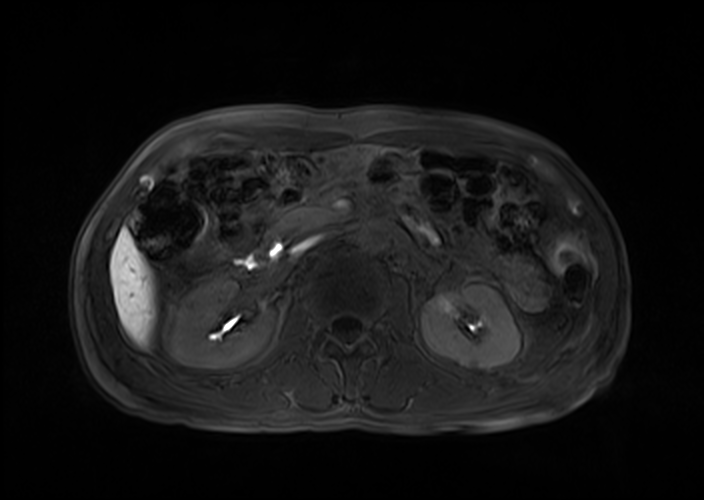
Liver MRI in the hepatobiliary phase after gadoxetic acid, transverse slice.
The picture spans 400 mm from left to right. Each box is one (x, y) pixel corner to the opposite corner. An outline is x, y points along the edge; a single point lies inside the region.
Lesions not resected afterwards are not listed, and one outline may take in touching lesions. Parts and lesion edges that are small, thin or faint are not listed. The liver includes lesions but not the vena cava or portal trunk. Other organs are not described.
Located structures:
- Liver: outline 122,228 127,230 151,270 155,319 151,341 145,345 134,343 126,335 110,283 112,250
- Right back muscle group (paraspinal): (299, 380)
- Left back muscle group (paraspinal): (403, 382)
No resected lesion lies on this slice.